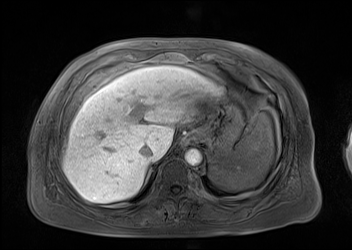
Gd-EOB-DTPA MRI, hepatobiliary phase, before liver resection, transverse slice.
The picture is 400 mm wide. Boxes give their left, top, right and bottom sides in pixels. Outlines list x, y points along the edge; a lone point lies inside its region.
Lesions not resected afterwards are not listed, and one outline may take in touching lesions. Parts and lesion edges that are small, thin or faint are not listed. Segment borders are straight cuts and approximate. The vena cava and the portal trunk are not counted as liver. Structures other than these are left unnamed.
The liver lies at outline (160, 66) (195, 71) (220, 87) (223, 94) (198, 98) (197, 113) (190, 121) (168, 125) (174, 131) (172, 140) (156, 161) (152, 160) (147, 145) (139, 150) (140, 155) (149, 159) (149, 165) (141, 186) (133, 194) (106, 203) (83, 198) (70, 183) (64, 165) (76, 116) (91, 96) (116, 79) (141, 68). The spleen occupies outline (261, 113) (268, 116) (271, 121) (273, 155) (268, 168) (255, 184) (244, 186) (243, 188) (228, 189) (216, 184) (209, 175) (210, 166) (225, 165) (232, 160) (241, 142) (252, 130) (257, 117).